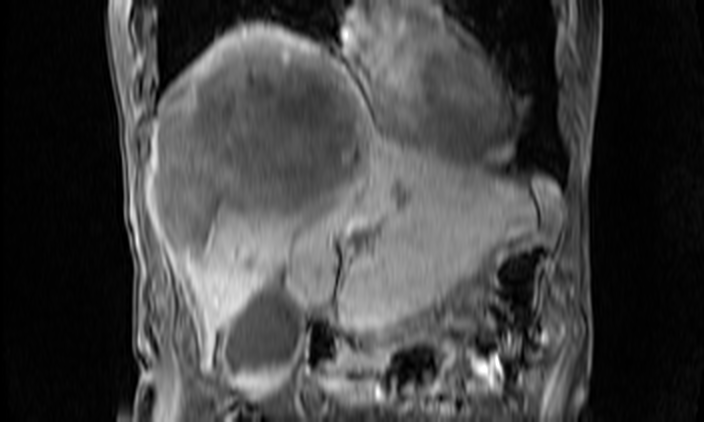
Hepatobiliary-phase MRI of the liver with Gd-EOB-DTPA, coronal reformatted image.
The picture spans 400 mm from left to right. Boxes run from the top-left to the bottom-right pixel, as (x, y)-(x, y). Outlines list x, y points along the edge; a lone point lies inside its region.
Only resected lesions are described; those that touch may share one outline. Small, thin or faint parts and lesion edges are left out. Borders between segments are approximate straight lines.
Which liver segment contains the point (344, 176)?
Segment 4.
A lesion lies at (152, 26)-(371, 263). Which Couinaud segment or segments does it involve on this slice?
Segment 8, extending into segment 4.
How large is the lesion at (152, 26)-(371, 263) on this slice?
About 147 mm.
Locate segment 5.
Outline (187, 274) (267, 275) (249, 291) (243, 309) (225, 323) (222, 331) (215, 333) (208, 374) (202, 367) (206, 357) (200, 330) (204, 317) (198, 315).
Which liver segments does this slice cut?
Segments 2, 3, 4, 5 and 8.
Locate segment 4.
Outline (303, 53) (323, 53) (343, 69) (361, 91) (373, 130) (391, 143) (385, 154) (389, 193) (383, 230) (351, 231) (327, 244) (337, 265) (331, 294) (324, 305) (308, 310) (296, 304) (284, 283) (300, 193).